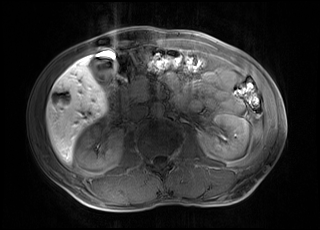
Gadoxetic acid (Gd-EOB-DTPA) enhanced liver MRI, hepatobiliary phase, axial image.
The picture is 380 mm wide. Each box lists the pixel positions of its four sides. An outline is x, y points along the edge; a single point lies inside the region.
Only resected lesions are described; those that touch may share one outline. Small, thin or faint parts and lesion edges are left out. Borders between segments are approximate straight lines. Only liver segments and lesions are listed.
{"segment 5": "(76, 89)", "segment 6": "(64, 125)", "lesion": "left=52, top=91, right=70, bottom=110; in segment 5; measuring 28 mm on this slice"}